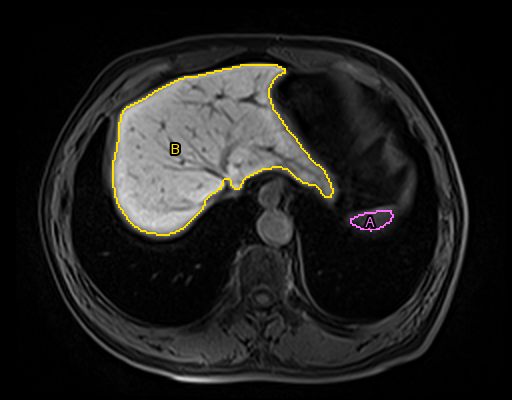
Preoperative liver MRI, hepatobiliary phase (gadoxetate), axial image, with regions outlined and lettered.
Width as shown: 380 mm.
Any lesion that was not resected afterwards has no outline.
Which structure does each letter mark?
A: spleen
B: liver